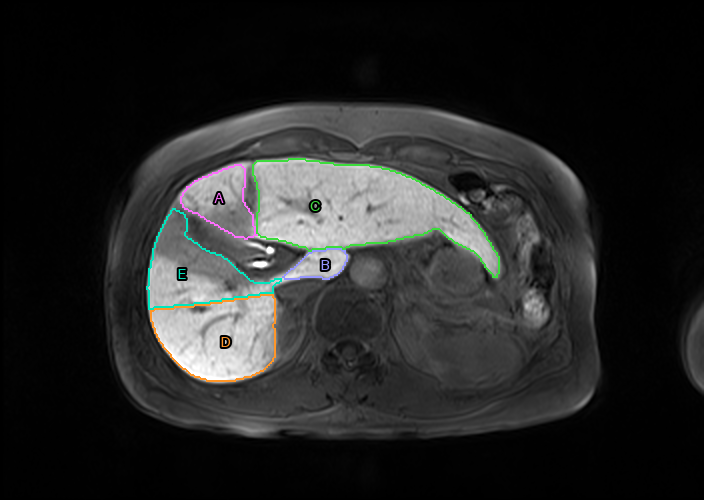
Preoperative liver MRI, hepatobiliary phase (gadoxetate), transverse slice, with lettered outlines.
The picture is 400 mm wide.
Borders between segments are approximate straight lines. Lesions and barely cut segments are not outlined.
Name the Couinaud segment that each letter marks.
A: segment IV
B: segment I
C: segment III
D: segment VI
E: segment V